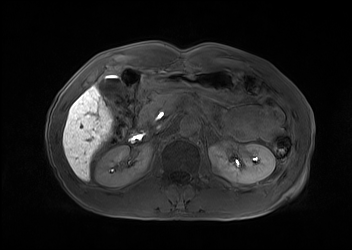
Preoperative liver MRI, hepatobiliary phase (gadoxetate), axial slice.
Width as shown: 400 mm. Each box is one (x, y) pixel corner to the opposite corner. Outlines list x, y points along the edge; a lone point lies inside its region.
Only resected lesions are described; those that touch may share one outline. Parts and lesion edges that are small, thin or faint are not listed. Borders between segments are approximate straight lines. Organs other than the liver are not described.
Segment V is seen at (90, 109). Segment VI: (81, 144).
No resected lesion lies on this slice.